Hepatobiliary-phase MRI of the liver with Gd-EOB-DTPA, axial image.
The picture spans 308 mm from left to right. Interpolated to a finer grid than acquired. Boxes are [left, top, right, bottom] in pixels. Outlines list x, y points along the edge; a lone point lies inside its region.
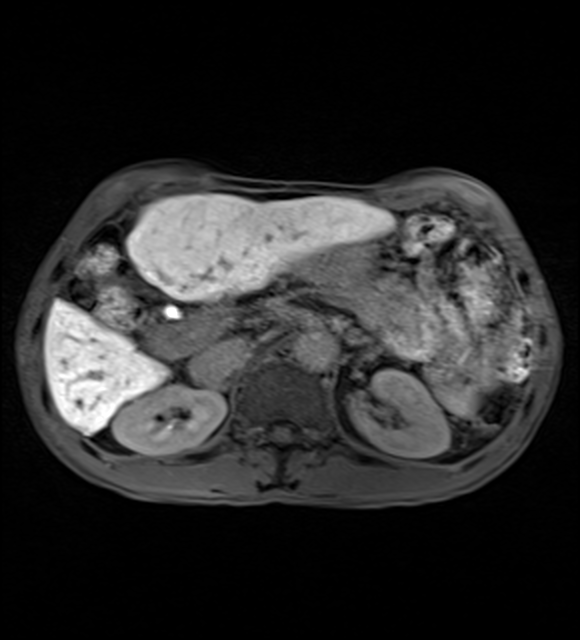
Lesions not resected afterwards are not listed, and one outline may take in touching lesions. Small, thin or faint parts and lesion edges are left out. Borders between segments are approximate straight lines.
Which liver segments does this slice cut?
Segments 3, 5 and 6.
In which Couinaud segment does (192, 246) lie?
Segment 3.
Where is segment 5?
Outline 58,300 83,312 104,330 125,338 136,352 159,367 48,379 44,338 50,310.
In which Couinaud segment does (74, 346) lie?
Segment 5.
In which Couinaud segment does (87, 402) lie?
Segment 6.